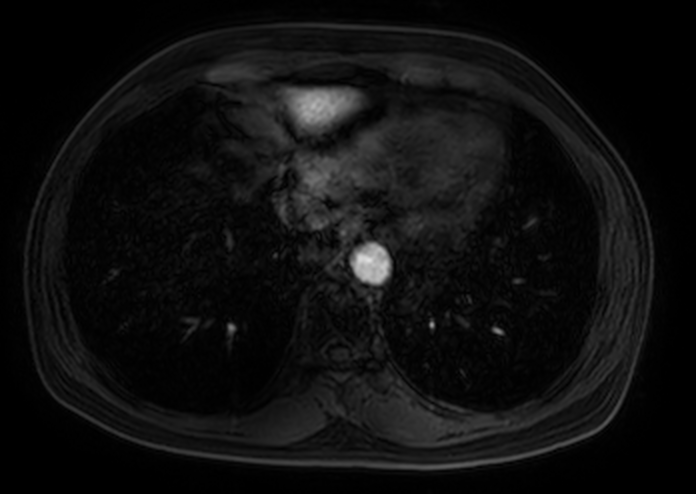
Liver MRI in the hepatobiliary phase after gadoxetic acid, axial slice.
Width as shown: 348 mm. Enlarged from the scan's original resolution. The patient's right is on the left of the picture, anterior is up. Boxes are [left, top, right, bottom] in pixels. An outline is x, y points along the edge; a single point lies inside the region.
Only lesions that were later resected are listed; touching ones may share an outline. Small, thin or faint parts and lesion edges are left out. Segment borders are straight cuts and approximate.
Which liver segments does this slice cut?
Segment II.
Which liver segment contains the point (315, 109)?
Segment II.